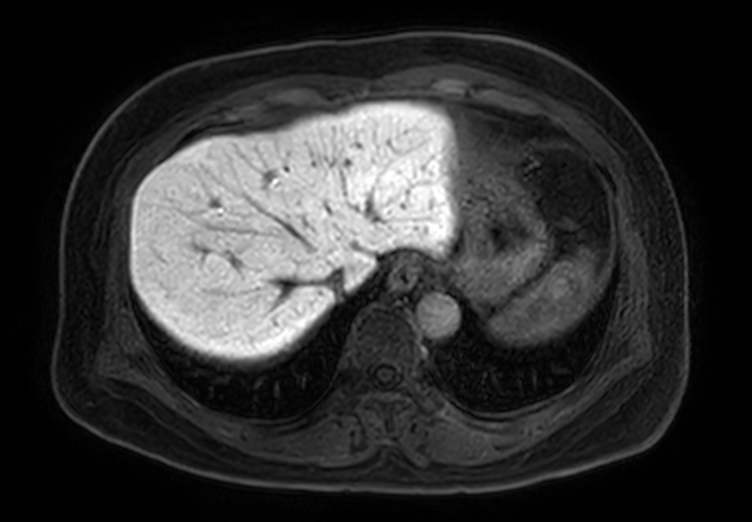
Preoperative liver MRI, hepatobiliary phase (gadoxetate), transverse slice.
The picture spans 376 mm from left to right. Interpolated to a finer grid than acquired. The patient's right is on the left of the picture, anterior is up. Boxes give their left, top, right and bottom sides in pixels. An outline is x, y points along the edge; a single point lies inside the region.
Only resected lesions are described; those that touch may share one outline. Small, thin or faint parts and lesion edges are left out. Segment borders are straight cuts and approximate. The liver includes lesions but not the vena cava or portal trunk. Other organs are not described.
Liver: left=130, top=102, right=453, bottom=357. The spleen occupies outline (582, 250) (589, 250) (593, 256) (593, 293) (589, 294) (587, 309) (569, 327) (529, 343) (508, 343) (494, 333) (494, 318) (505, 316) (524, 300) (533, 298) (536, 288) (558, 264) (571, 262).
This slice passes through no resected lesion.